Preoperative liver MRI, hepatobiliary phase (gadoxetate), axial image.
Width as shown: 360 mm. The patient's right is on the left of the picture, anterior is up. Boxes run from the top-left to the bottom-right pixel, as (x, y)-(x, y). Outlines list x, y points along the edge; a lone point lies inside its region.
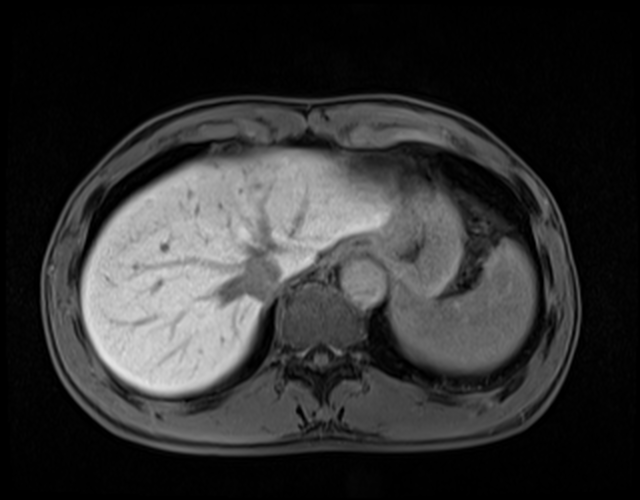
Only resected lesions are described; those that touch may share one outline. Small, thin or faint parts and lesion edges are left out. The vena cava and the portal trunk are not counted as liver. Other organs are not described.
The liver is seen at outline (272, 150) (327, 150) (371, 170) (391, 196) (389, 219) (336, 239) (285, 281) (272, 257) (281, 245) (254, 253) (231, 285) (257, 300) (257, 329) (241, 363) (221, 381) (183, 395) (150, 395) (128, 387) (84, 333) (80, 278) (94, 238) (118, 206) (166, 176) (202, 162). The spleen is seen at outline (504, 240) (513, 242) (523, 254) (533, 284) (531, 317) (519, 343) (503, 359) (471, 371) (416, 359) (398, 339) (390, 321) (396, 286) (401, 284) (407, 301) (412, 304) (463, 300) (482, 287) (488, 264).